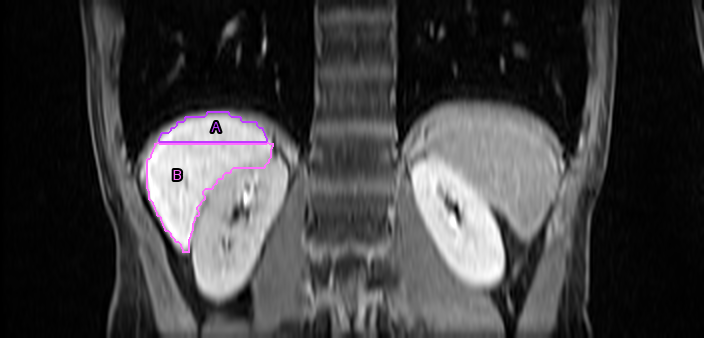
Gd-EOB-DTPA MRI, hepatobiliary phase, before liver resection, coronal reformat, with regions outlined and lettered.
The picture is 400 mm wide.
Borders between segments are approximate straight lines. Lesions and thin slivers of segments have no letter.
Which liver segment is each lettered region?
A: segment VII
B: segment VI